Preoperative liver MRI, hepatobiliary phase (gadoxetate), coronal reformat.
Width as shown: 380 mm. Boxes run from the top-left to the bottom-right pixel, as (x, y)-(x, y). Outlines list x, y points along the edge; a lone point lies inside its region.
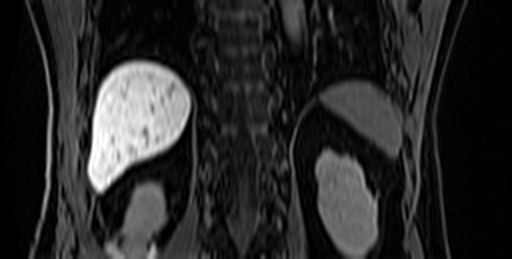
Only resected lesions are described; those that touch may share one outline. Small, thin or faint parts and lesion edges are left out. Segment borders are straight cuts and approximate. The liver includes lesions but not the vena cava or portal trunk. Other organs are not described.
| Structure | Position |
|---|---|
| liver | (88, 61)-(189, 189) |
| spleen | outline (343, 81) (368, 85) (380, 93) (397, 114) (395, 120) (399, 122) (397, 128) (401, 138) (397, 142) (398, 157) (385, 153) (365, 133) (359, 133) (338, 112) (322, 104) (322, 94) |